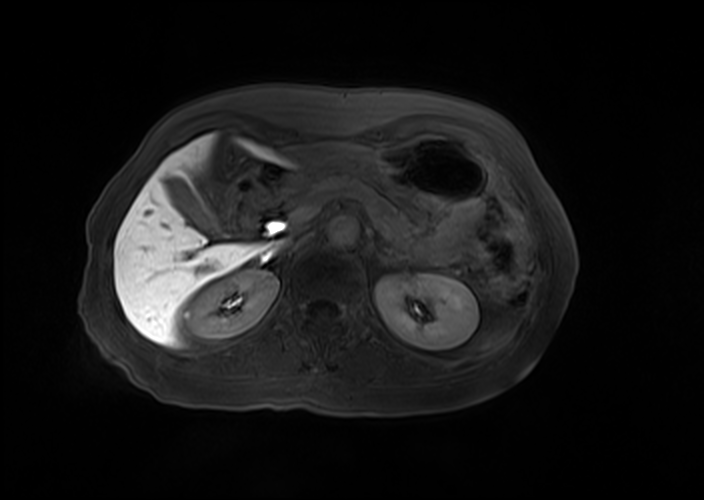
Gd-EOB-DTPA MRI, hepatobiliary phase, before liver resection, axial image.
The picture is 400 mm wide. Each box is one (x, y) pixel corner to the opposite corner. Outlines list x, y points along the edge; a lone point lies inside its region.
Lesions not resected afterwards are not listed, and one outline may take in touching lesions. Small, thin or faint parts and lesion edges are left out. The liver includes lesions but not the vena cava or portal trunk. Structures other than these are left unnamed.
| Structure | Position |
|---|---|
| liver | outline 204,134 217,134 205,157 187,169 165,168 169,175 162,175 161,183 167,201 210,246 257,246 277,242 277,249 273,253 256,253 186,295 175,310 175,333 181,338 181,347 170,347 148,339 126,317 114,283 114,242 132,204 162,162 172,152 |
| right back muscle group (paraspinal) | (268, 356) |
| left back muscle group (paraspinal) | (371, 360) |
This slice passes through no resected lesion.